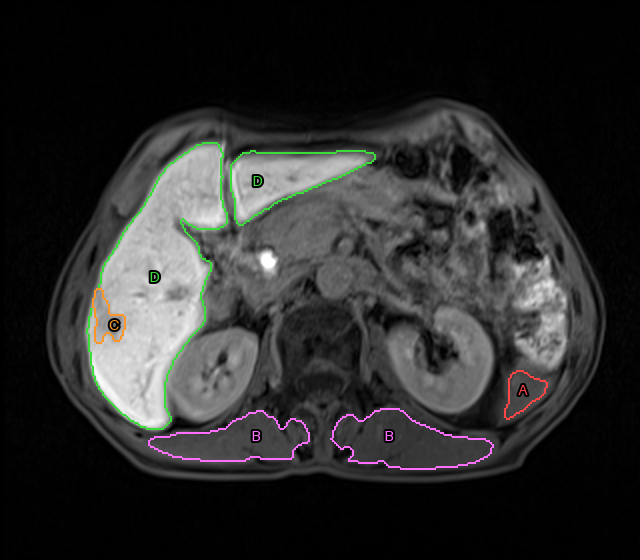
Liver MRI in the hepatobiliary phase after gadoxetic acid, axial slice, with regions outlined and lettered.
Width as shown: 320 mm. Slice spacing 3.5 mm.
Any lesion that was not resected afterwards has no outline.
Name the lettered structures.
A: spleen
B: back muscle group (paraspinal)
C: hepatic lesion (later resected)
D: liver